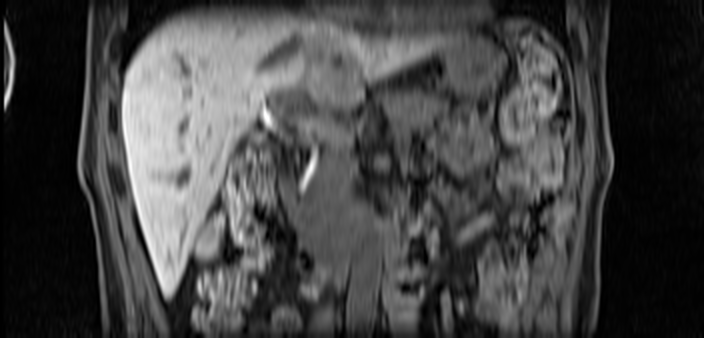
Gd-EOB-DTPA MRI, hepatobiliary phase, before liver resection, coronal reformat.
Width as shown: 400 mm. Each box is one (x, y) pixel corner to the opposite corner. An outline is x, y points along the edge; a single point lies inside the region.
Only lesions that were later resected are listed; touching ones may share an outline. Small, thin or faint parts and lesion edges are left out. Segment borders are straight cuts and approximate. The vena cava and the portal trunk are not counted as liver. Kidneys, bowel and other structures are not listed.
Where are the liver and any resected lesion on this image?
The liver occupies outline 186,11 295,11 310,36 340,32 377,42 441,46 397,68 383,83 367,83 360,105 317,105 302,84 292,99 277,101 269,120 255,120 257,130 247,131 229,149 233,157 227,159 215,199 199,217 175,294 165,300 134,204 120,101 138,48 157,26. The focal liver lesion lies at outline 313,32 338,37 339,48 353,48 357,54 361,64 357,72 365,83 359,85 354,105 327,105 324,99 312,93 314,75 306,72 302,59 310,56 306,38, 48 mm across on this slice.